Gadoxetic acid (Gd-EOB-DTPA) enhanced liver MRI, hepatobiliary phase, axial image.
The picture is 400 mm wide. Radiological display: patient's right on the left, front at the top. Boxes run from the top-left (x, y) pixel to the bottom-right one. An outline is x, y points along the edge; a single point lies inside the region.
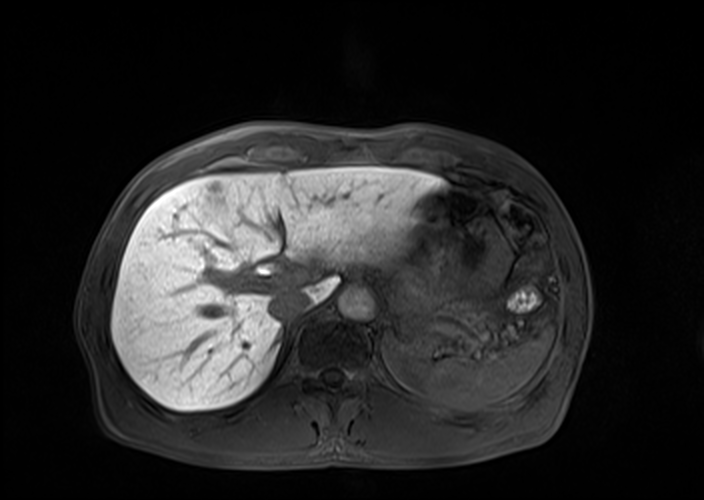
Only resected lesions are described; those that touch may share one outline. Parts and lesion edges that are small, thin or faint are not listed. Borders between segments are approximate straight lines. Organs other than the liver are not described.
Segment I occupies outline 328,276 337,276 339,278 339,283 323,301 314,303 308,297 306,288 312,284 315,284 316,282 319,282 320,280 323,280 324,278 327,278. Segment III lies at outline 360,166 415,170 437,176 443,183 413,204 413,225 393,251 345,259 332,259 327,255 292,259 286,253 288,232 282,217 282,176 296,170. Segment IV occupies outline 220,174 281,176 281,213 273,220 273,229 279,236 279,249 275,253 256,259 186,187 190,180. Segment VII occupies outline 114,304 192,310 267,308 267,313 279,324 279,351 259,385 241,399 211,409 174,409 140,387 122,363 112,337. Segment VIII lies at outline 182,184 255,258 220,277 217,287 228,296 265,296 269,300 267,307 192,309 114,303 122,258 132,232 144,212 160,196. Focal liver lesion: outline 210,178 219,180 219,183 223,184 223,193 225,194 227,201 225,202 225,205 222,205 221,207 212,205 212,202 204,189 206,180 209,180, lying in segment IV, 18 mm across on this slice, darker than the surrounding parenchyma.